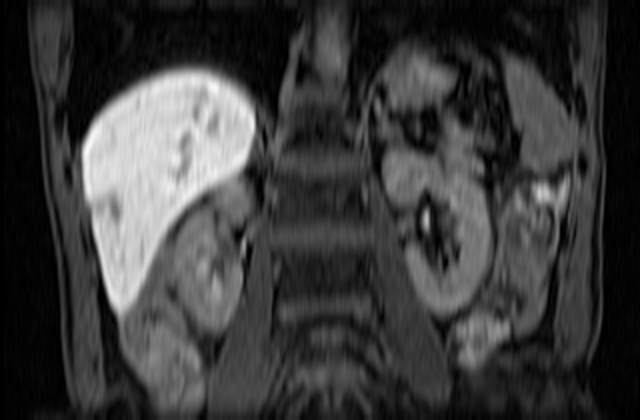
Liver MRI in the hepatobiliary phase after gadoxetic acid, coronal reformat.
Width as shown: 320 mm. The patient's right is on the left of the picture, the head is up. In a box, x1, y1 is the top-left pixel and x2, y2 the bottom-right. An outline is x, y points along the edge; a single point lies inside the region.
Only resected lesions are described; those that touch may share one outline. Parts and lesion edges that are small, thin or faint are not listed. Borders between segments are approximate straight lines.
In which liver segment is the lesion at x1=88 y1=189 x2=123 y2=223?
S6.
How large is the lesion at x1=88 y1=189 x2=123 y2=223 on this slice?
About 19 mm.
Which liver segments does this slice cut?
S6 and S7.
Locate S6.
Outline 88,139 251,140 244,167 219,181 210,195 197,195 179,211 175,229 161,239 147,267 145,285 133,306 125,309 122,321 112,313 86,201 80,148.
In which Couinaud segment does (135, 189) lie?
S6.